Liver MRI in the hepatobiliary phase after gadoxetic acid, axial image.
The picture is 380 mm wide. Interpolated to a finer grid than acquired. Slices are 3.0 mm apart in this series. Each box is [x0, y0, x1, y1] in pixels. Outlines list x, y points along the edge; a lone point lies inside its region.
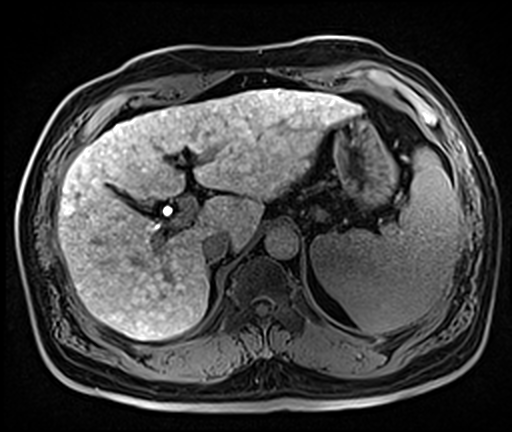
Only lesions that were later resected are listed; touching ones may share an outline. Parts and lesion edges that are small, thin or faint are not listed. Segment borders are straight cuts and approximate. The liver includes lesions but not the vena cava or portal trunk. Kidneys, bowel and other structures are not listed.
{"liver": "outline 252,90 329,94 357,104 359,111 324,127 307,154 305,167 273,195 257,200 263,206 261,217 255,231 241,247 234,247 230,234 225,231 216,231 201,240 207,305 197,323 161,339 136,339 104,323 78,295 58,237 58,214 68,170 90,144 116,124 150,112", "spleen": "outline 424,150 433,154 457,204 451,273 425,313 409,323 372,331 358,325 324,289 316,277 312,242 332,232 369,232 374,240 397,234 402,229 402,214 412,201 416,160"}
No resected lesion lies on this slice.